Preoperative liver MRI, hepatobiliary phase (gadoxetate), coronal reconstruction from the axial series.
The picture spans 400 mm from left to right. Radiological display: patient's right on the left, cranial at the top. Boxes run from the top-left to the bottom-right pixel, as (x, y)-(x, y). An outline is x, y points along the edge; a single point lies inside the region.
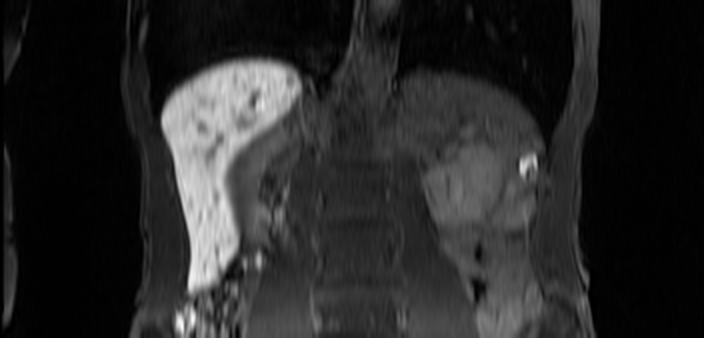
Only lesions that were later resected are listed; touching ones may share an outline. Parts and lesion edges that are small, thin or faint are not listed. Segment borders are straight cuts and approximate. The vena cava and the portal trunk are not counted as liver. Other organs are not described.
{"liver": "outline (229, 58) (278, 58) (297, 75) (299, 93) (286, 110) (275, 112) (275, 120) (260, 136) (249, 136) (249, 146) (235, 154) (221, 183) (229, 191) (233, 220) (239, 228) (237, 252) (210, 284) (188, 289) (190, 233) (172, 149) (162, 130) (162, 112) (174, 91) (186, 85) (193, 74)", "spleen": "outline (447, 79) (482, 79) (493, 90) (502, 90) (515, 106) (525, 107) (541, 135) (521, 136) (518, 131) (489, 131) (486, 126) (473, 126) (468, 117) (482, 116) (484, 112) (476, 109) (474, 99) (445, 89)"}
No lesion that was later resected is cut by this slice.